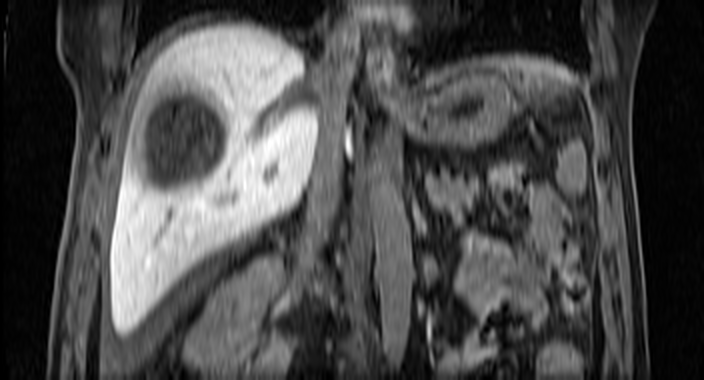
Gadoxetic acid (Gd-EOB-DTPA) enhanced liver MRI, hepatobiliary phase, coronal reformatted image.
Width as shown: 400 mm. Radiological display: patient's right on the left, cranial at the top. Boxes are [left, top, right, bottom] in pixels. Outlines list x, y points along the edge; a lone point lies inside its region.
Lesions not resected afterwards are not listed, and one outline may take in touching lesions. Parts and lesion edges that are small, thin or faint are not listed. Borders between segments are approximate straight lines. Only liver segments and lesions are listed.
S5 is seen at [110, 153, 311, 331]. S8: [126, 26, 319, 152]. The lesion lies at [136, 69, 229, 194], in S8 with extension into S5, 74 mm across on this slice, hypointense to the surrounding liver.